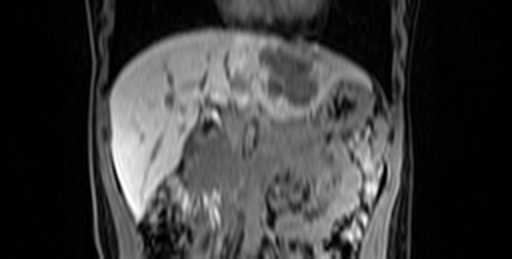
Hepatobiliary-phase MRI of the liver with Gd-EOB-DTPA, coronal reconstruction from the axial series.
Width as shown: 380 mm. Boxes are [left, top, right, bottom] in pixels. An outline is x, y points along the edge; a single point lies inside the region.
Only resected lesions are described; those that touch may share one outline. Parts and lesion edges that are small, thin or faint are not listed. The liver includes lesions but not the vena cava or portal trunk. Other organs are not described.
{"liver": "outline 199,28 258,32 285,45 321,45 355,61 367,83 337,80 305,112 266,112 258,100 236,104 233,97 225,104 203,100 175,168 157,183 137,218 114,164 112,90 122,69 144,49 175,32 197,32", "spleen": "outline 377,121 382,121 385,126 385,140 383,142 384,157 375,157 372,152 374,142 378,136 378,130 376,128", "lesion": "outline 264,49 279,49 281,53 293,53 294,56 303,53 319,86 311,108 274,104 280,98 268,91 262,79 270,74 260,71 258,57; measuring 56 mm on this slice; hypointense relative to the liver"}